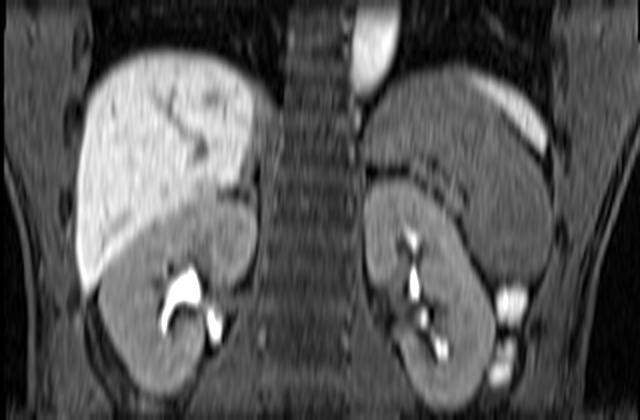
Gd-EOB-DTPA MRI, hepatobiliary phase, before liver resection, coronal reformatted image.
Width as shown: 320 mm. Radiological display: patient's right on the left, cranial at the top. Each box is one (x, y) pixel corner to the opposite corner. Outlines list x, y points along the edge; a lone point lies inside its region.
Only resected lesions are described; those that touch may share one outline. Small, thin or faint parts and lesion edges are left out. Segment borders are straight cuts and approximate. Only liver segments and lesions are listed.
{"segment 2": "outline 475,77 490,77 493,84 502,84 505,91 516,91 529,110 535,113 543,139 531,139 520,120 513,118 504,104 497,104 486,90 478,89", "segment 6": "outline 78,182 225,182 225,187 211,188 208,195 197,195 194,202 181,202 166,216 155,216 109,260 94,286 83,286 76,257", "segment 7": "(78, 49) to (251, 181)"}